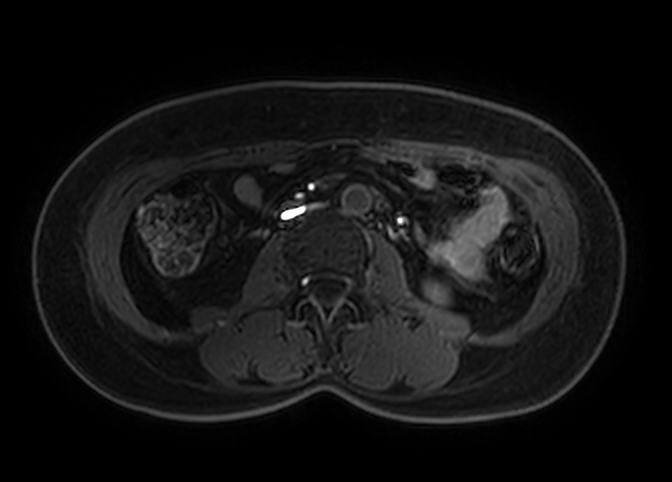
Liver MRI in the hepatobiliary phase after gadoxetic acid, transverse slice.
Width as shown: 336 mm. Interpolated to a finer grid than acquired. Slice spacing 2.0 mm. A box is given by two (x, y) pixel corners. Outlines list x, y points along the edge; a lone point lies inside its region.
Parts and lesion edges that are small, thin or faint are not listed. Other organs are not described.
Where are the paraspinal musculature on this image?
The right paraspinal musculature occupies (198, 312)-(317, 383). The left paraspinal musculature occupies (340, 316)-(459, 395).